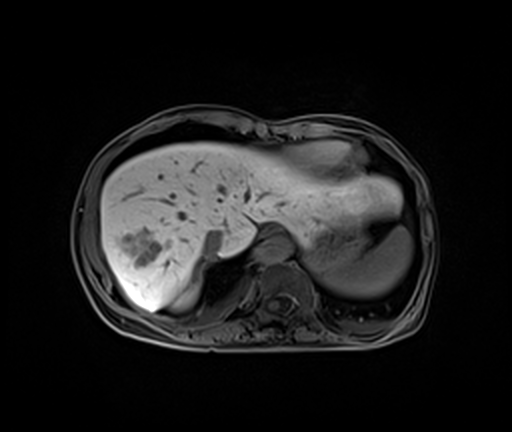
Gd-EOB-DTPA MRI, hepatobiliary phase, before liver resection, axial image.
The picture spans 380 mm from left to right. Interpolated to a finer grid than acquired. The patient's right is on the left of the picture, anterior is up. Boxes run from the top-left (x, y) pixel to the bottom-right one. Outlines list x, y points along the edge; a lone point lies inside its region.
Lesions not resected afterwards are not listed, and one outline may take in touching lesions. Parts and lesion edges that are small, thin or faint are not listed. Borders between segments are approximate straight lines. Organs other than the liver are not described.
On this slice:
- Segment 1: (218, 214) to (255, 257)
- Segment 2: outline 232,146 275,156 318,180 347,182 360,176 385,178 393,182 399,190 399,209 395,213 372,215 355,223 330,225 318,233 309,245 304,245 283,223 258,223 244,215
- Segment 4: outline 196,142 213,142 214,144 231,146 243,215 234,211 224,194 204,169 204,166 198,161 194,152 188,147 188,144 195,144
- Segment 7: outline 114,172 121,174 207,232 201,244 201,251 191,266 187,285 171,301 157,309 146,309 138,305 126,293 112,271 102,247 100,202 104,184
- Segment 8: outline 176,144 187,144 235,212 222,219 217,224 217,229 204,231 116,171 122,164 140,154
- Liver lesion: (118, 230) to (159, 265); located in segment 7; measuring 31 mm on this slice; hypointense to the surrounding liver